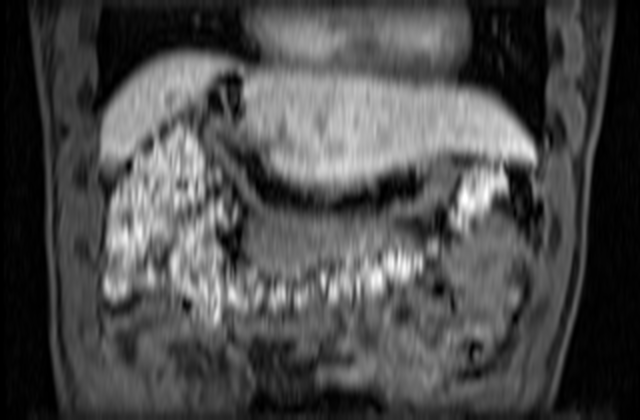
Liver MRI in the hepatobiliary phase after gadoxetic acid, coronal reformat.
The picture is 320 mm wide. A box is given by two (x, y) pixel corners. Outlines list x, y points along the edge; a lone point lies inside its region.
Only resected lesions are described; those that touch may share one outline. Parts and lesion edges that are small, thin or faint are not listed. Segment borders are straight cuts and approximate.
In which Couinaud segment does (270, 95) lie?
Segment IV.
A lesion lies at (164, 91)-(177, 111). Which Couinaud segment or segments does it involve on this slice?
Segment VIII.
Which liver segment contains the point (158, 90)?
Segment VIII.
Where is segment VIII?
(102, 56)-(187, 160).
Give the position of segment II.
(270, 76)-(525, 140).
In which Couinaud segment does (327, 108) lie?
Segment II.
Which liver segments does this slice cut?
Segments II, III, IV and VIII.